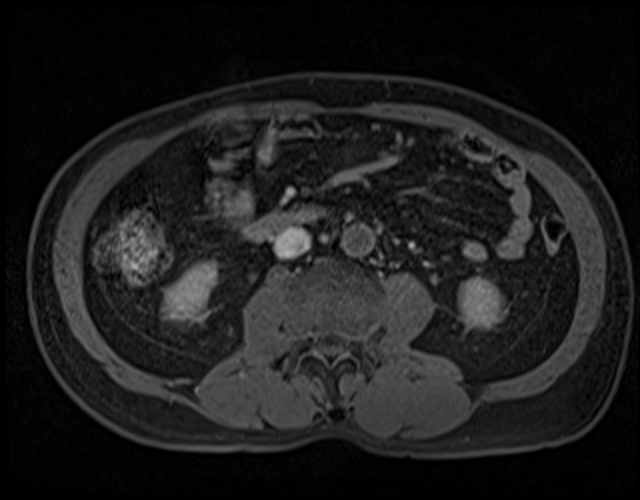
Preoperative liver MRI, hepatobiliary phase (gadoxetate), axial slice.
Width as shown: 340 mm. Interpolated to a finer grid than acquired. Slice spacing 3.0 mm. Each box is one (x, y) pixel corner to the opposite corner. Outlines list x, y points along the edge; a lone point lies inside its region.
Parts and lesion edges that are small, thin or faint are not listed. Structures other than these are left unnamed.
Findings:
- Right back muscle group (paraspinal): (196, 368) to (323, 429)
- Left back muscle group (paraspinal): (338, 366) to (467, 435)